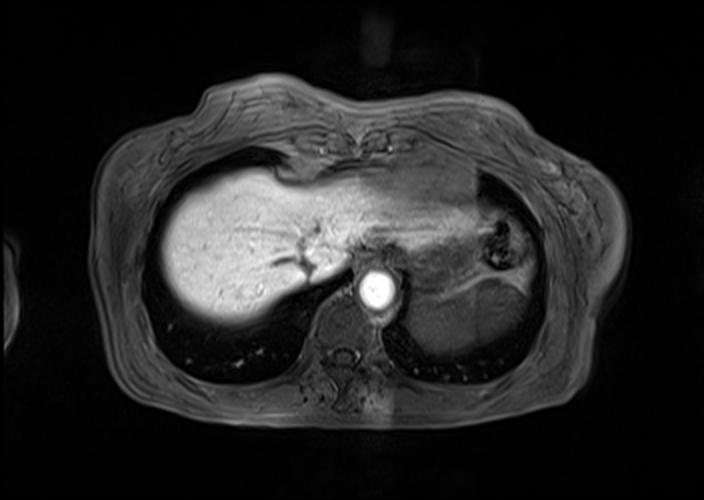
Preoperative liver MRI, hepatobiliary phase (gadoxetate), axial image.
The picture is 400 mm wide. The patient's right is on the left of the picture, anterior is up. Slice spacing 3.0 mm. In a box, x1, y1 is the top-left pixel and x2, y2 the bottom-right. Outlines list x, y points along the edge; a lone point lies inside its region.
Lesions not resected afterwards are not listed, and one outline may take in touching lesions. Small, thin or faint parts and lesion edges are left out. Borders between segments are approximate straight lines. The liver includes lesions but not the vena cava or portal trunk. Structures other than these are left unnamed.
Findings:
- Liver: outline 256,170 294,188 371,184 408,214 457,210 471,218 471,227 463,235 419,247 404,245 387,225 368,227 343,248 347,263 325,281 312,281 316,268 308,263 303,281 253,317 212,317 176,293 164,265 164,238 190,196
- Spleen: x1=412 y1=288 x2=521 y2=349